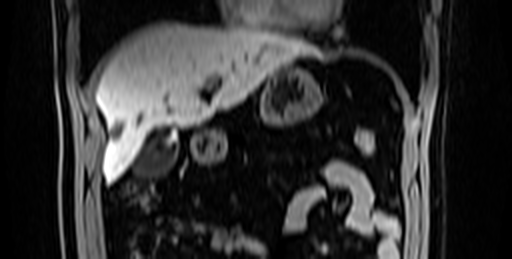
Gadoxetic acid (Gd-EOB-DTPA) enhanced liver MRI, hepatobiliary phase, coronal reconstruction from the axial series.
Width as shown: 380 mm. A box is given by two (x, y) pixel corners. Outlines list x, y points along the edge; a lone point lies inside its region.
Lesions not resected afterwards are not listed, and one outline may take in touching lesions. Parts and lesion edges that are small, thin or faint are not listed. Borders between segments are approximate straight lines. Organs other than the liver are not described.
S2: outline (239, 28) (262, 28) (264, 32) (284, 32) (286, 36) (298, 36) (307, 45) (313, 45) (319, 55) (296, 56) (290, 64) (282, 64) (262, 80) (224, 80) (232, 63). S3 occupies outline (223, 81) (259, 81) (259, 83) (237, 104) (231, 104) (229, 108) (214, 108) (212, 101) (220, 91). S4: outline (153, 24) (192, 24) (194, 28) (222, 28) (224, 32) (235, 33) (233, 55) (225, 75) (213, 76) (199, 90) (199, 99) (206, 101) (208, 105) (211, 101) (213, 112) (197, 124) (156, 124). S5 lies at outline (105, 113) (155, 113) (155, 124) (145, 134) (133, 160) (112, 181) (106, 180) (104, 172) (104, 154) (110, 140). S8 occupies outline (150, 25) (155, 112) (103, 113) (96, 94) (114, 49) (118, 49) (122, 41) (127, 40) (133, 32) (149, 28). The focal liver lesion is seen at outline (115, 117) (124, 117) (125, 118) (125, 128) (123, 130) (123, 132) (121, 134) (121, 136) (119, 138) (119, 140) (118, 141) (113, 141) (112, 140) (112, 138) (110, 136) (110, 126) (114, 124) (114, 118), in S5, longest diameter 20 mm here, hypointense to the surrounding liver.